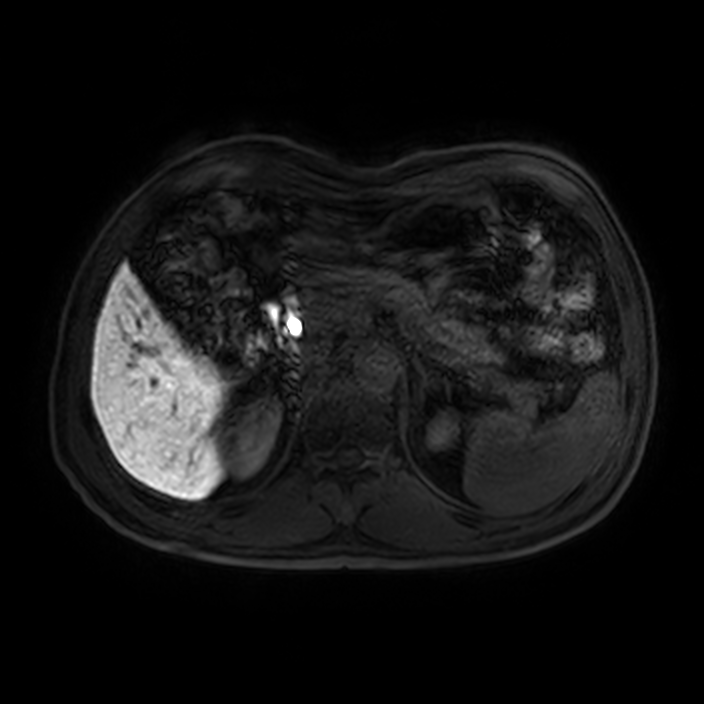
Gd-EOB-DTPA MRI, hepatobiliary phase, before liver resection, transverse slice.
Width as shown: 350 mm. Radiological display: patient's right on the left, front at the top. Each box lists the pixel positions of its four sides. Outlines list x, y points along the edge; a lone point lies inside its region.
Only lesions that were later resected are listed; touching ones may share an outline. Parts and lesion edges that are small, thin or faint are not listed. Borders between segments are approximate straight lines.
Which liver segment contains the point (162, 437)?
Segment VI (right posterior section, inferior).
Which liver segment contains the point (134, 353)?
Segment V (right anterior section, inferior).
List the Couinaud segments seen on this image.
Segments V and VI.